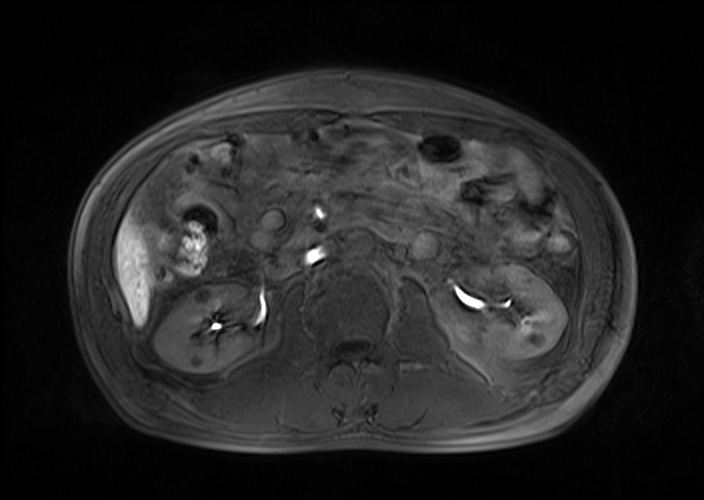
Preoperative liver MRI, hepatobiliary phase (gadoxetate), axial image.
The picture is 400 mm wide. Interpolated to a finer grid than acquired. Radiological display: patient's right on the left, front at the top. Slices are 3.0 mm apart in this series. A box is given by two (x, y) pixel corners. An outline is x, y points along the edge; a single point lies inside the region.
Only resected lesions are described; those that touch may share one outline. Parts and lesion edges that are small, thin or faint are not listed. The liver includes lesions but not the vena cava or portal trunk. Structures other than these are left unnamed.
Liver: outline (124, 222) (131, 224) (143, 248) (147, 311) (141, 323) (136, 323) (132, 317) (118, 273) (118, 234). The right paraspinal musculature lies at (306, 408). Left paraspinal musculature: (423, 401).
This slice passes through no resected lesion.